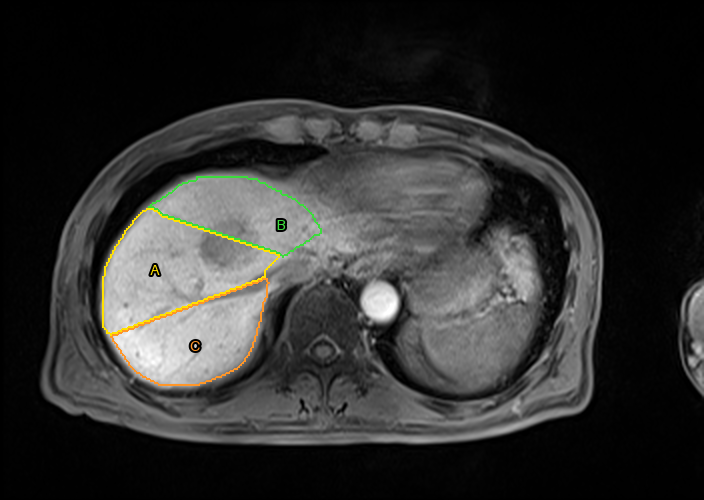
Liver MRI in the hepatobiliary phase after gadoxetic acid, axial slice, with regions outlined and lettered.
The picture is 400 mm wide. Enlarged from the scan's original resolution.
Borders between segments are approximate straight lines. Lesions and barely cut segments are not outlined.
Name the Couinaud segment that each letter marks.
A: segment VIII
B: segment IV
C: segment VII